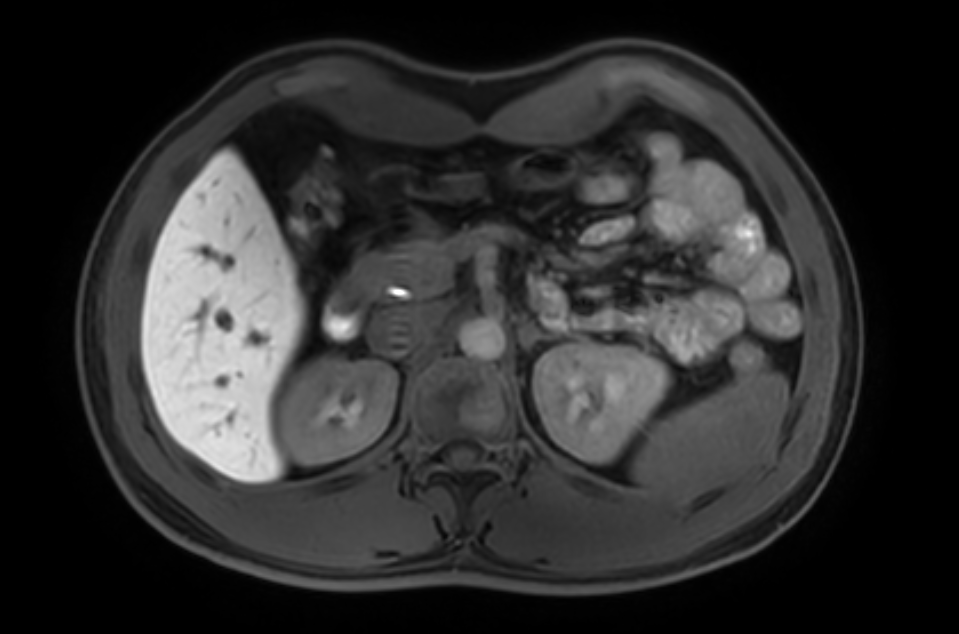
Hepatobiliary-phase MRI of the liver with Gd-EOB-DTPA, axial slice.
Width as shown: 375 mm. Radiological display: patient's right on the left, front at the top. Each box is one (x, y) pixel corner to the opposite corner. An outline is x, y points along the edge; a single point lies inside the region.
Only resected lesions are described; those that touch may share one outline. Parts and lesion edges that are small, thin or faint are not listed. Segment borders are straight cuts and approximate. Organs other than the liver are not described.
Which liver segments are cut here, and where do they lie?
Segment V (right anterior section, inferior) lies at outline 224,150 239,157 255,180 294,267 303,306 296,343 287,362 144,359 141,315 157,242 180,196. Segment VI (right posterior section, inferior): outline 144,360 284,363 268,402 268,430 280,459 280,474 268,481 240,481 180,444 157,412.